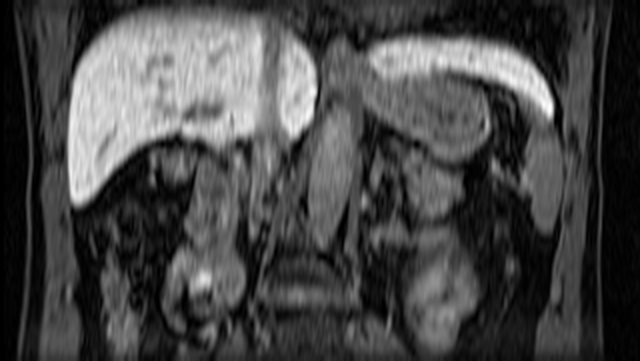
Gd-EOB-DTPA MRI, hepatobiliary phase, before liver resection, coronal reconstruction from the axial series.
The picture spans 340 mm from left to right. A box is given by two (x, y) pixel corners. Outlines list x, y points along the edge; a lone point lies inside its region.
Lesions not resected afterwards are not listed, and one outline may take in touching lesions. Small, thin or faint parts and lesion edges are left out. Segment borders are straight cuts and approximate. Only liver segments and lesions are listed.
{"segment I": "outline (285, 39) (299, 40) (315, 74) (313, 117) (309, 119) (307, 128) (301, 129) (292, 140) (280, 128) (272, 111) (272, 102) (268, 100) (268, 91)", "segment II": "outline (387, 39) (490, 39) (493, 45) (510, 45) (531, 63) (547, 94) (525, 95) (502, 78) (451, 68) (427, 72) (424, 78) (383, 78) (370, 57)", "segment V": "outline (70, 113) (249, 113) (251, 122) (244, 134) (235, 136) (228, 151) (213, 151) (208, 140) (187, 140) (184, 134) (147, 140) (109, 170) (86, 202) (73, 202) (68, 179)", "segment VIII": "outline (143, 6) (230, 6) (233, 11) (246, 11) (249, 17) (254, 17) (261, 29) (263, 60) (261, 77) (251, 97) (251, 111) (70, 112) (74, 80) (82, 57) (111, 23) (118, 23) (127, 11) (140, 11)"}
No resected lesion lies on this slice.